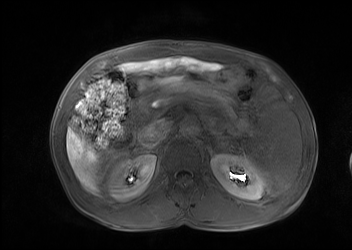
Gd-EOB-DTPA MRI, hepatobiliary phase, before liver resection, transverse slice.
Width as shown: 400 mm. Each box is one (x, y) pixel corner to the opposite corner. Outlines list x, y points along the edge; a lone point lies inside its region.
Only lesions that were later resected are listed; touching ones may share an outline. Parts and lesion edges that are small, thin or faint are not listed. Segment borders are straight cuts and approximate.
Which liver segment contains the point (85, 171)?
Segment VI.
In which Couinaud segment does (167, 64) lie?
Segment III.
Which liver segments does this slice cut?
Segments III, V and VI.
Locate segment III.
Outline 169,56 189,56 207,62 219,63 223,67 219,70 205,70 200,72 189,71 185,68 176,68 164,72 128,72 122,71 118,67 118,65 122,63 149,61.